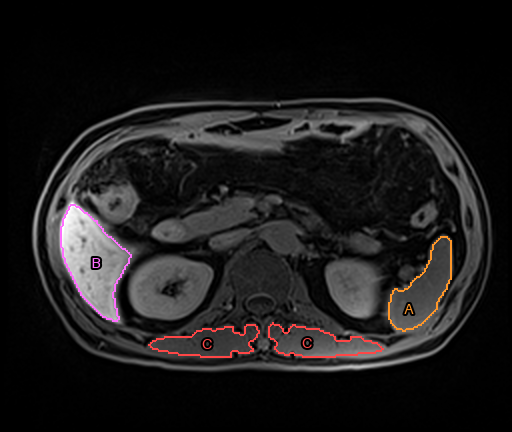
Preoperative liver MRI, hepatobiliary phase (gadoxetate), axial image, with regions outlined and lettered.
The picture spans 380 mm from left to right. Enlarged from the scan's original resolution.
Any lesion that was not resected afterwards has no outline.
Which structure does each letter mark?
A: spleen
B: liver
C: paraspinal muscle group (erector spinae)